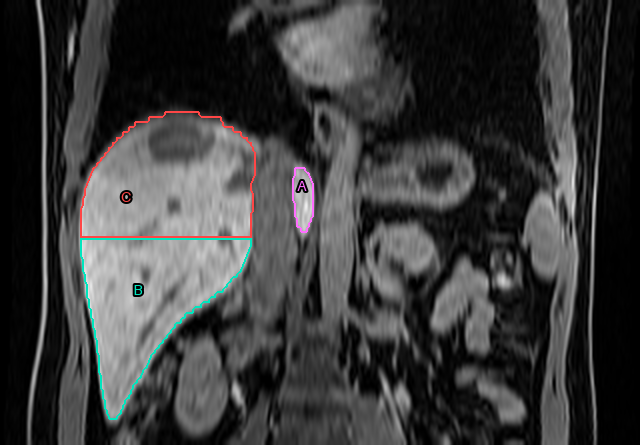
Hepatobiliary-phase MRI of the liver with Gd-EOB-DTPA, coronal reconstruction from the axial series, with regions outlined and lettered.
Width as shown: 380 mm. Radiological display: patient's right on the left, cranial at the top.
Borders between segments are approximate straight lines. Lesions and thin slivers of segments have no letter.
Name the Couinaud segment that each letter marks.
A: segment 1
B: segment 5
C: segment 8